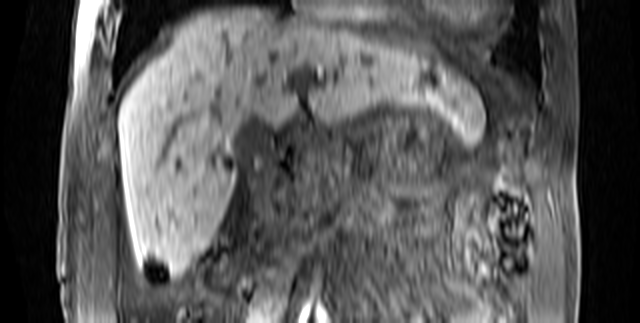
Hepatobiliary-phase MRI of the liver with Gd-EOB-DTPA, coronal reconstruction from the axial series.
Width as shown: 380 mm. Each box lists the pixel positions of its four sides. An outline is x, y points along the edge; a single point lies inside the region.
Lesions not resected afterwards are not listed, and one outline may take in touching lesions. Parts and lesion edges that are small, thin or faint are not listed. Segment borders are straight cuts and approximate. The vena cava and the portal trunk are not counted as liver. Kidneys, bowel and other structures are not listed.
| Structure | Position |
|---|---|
| liver | outline (213, 5) (358, 30) (465, 71) (483, 112) (477, 139) (465, 140) (434, 105) (398, 100) (323, 120) (310, 104) (326, 84) (322, 71) (288, 70) (293, 114) (265, 120) (249, 110) (239, 122) (227, 142) (235, 170) (221, 220) (203, 251) (155, 292) (132, 240) (120, 107) (182, 21) |
No resected lesion lies on this slice.